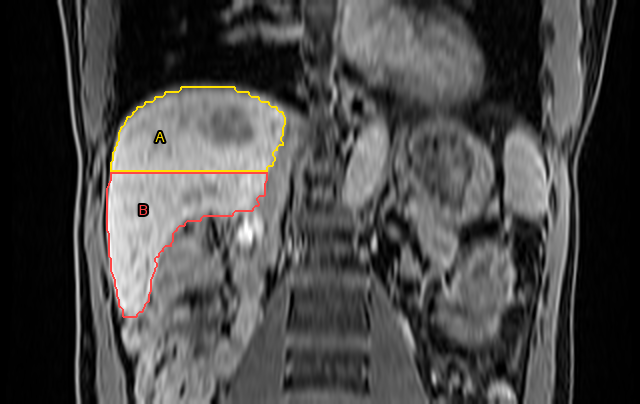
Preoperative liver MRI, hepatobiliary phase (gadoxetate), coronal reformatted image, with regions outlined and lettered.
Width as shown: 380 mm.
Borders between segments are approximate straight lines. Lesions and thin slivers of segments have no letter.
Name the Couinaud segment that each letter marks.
A: segment 7
B: segment 6